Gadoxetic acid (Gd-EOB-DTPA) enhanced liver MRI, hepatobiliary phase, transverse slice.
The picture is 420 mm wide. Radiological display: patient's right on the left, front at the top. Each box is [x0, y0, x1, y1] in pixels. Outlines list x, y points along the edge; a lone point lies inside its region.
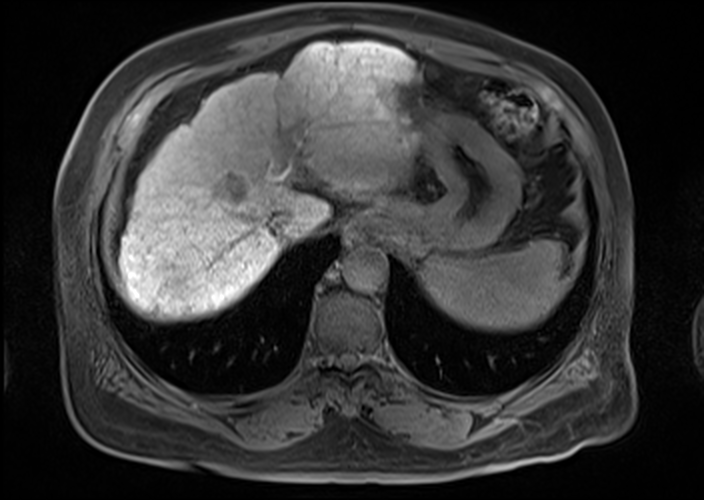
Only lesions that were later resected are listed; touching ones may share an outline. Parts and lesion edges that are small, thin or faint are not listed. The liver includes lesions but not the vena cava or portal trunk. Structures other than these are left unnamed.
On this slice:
- Liver: outline 316,40 385,42 417,64 415,79 395,92 411,157 355,195 328,191 302,161 289,187 325,200 325,221 292,237 288,214 270,213 275,259 219,309 187,319 134,309 118,252 138,176 158,146 216,90 254,74 279,82
- Spleen: outline 538,242 555,242 561,246 561,291 555,303 545,313 540,313 535,321 519,325 470,323 446,311 428,291 426,274 434,266 471,266 490,256 521,252 524,246